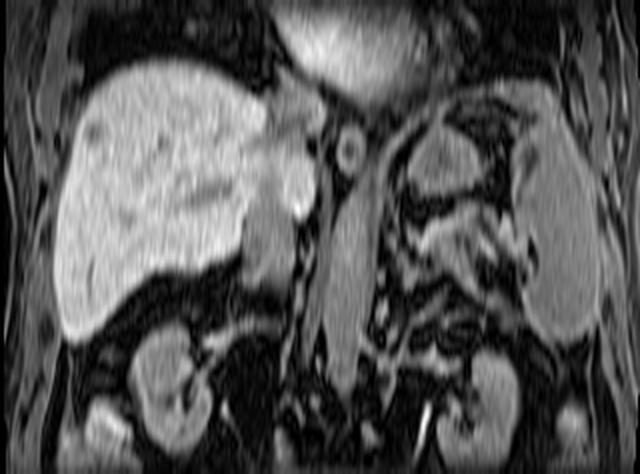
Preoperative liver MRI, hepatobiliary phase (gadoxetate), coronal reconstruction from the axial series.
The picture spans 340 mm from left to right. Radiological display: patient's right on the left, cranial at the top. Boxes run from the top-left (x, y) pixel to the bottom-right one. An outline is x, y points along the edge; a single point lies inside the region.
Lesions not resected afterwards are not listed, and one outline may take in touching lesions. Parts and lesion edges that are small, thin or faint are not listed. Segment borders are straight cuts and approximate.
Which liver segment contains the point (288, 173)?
S1.
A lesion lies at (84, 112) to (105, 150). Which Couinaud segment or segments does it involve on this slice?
S8.
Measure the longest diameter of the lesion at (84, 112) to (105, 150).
About 21 mm.
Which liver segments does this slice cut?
S1, S5 and S8.